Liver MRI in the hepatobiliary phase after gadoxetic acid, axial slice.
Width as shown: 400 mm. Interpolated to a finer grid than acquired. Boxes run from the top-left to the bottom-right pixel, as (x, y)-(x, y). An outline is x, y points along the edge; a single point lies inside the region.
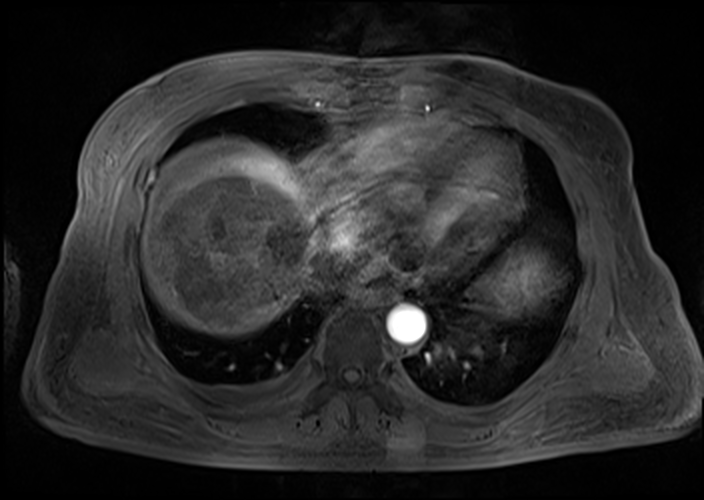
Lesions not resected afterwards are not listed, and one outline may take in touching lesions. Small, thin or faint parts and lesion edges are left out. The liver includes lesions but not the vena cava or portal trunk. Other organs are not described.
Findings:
- Liver: outline (234, 146) (255, 146) (269, 152) (293, 172) (301, 193) (311, 206) (313, 227) (297, 270) (299, 285) (293, 301) (257, 331) (218, 335) (196, 331) (174, 321) (152, 299) (144, 279) (144, 228) (148, 200) (158, 174) (206, 150) and point (524, 285)
- Focal liver lesion: outline (214, 174) (241, 174) (256, 182) (265, 182) (278, 192) (291, 196) (305, 214) (303, 261) (287, 299) (265, 317) (247, 325) (208, 327) (176, 315) (158, 295) (146, 261) (146, 220) (162, 207) (166, 196) (184, 182); measuring 95 mm on this slice